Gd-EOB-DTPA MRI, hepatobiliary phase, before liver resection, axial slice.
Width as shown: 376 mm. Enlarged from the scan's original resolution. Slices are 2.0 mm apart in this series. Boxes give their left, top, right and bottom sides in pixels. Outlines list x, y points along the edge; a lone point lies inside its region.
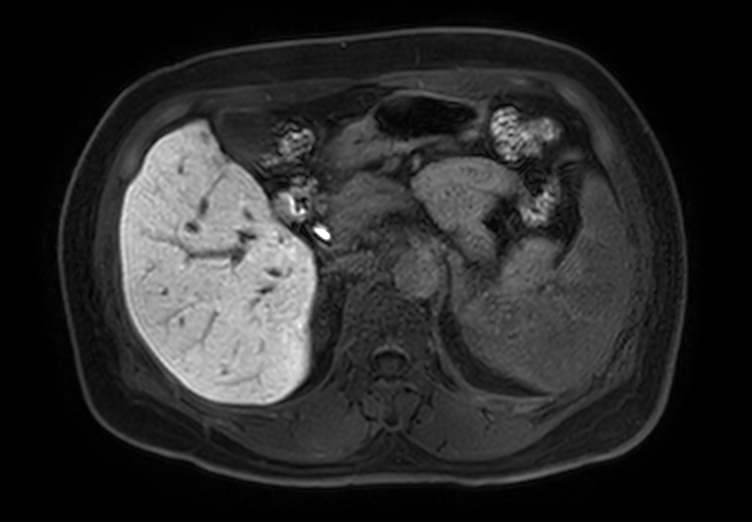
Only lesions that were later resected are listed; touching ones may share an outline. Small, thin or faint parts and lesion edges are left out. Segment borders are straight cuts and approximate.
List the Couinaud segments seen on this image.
Segments V and VI.
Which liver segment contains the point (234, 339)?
Segment VI.
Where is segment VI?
Outline (122, 272) (315, 280) (305, 322) (307, 367) (303, 377) (283, 397) (267, 403) (216, 401) (192, 391) (160, 361) (138, 331) (126, 303).
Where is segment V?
Outline (198, 122) (205, 124) (223, 157) (247, 172) (261, 188) (271, 217) (309, 250) (315, 279) (122, 271) (120, 218) (126, 190) (160, 138).